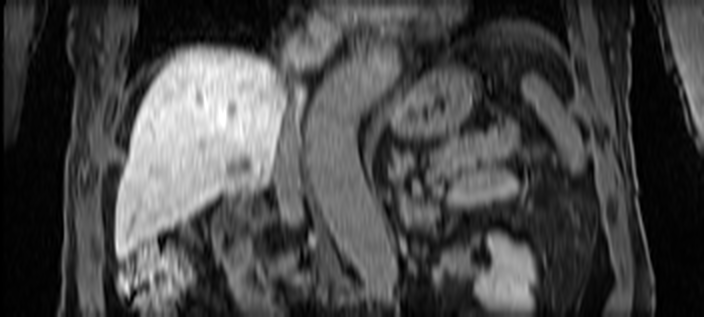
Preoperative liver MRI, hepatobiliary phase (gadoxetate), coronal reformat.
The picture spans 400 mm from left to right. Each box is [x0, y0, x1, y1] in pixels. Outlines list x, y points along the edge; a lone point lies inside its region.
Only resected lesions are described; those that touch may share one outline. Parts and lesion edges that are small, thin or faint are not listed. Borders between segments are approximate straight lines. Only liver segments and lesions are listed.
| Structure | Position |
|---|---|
| segment V | [114, 143, 275, 258] |
| segment VIII | [132, 48, 285, 142] |
No resected lesion lies on this slice.